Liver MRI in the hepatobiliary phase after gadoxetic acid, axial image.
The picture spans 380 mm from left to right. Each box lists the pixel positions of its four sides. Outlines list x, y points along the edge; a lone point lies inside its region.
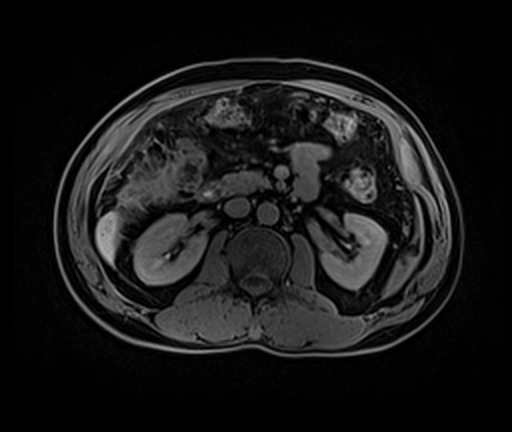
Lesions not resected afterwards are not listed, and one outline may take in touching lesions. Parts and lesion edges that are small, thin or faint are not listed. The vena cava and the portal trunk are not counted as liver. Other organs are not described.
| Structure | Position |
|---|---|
| liver | left=96, top=212, right=115, bottom=265 |
| right paraspinal muscle group (erector spinae) | left=156, top=298, right=249, bottom=339 |
| left paraspinal muscle group (erector spinae) | left=262, top=304, right=363, bottom=345 |
No resected lesion lies on this slice.